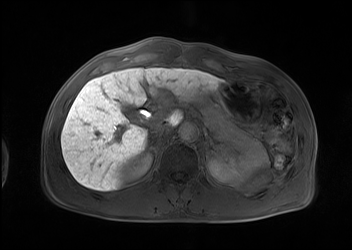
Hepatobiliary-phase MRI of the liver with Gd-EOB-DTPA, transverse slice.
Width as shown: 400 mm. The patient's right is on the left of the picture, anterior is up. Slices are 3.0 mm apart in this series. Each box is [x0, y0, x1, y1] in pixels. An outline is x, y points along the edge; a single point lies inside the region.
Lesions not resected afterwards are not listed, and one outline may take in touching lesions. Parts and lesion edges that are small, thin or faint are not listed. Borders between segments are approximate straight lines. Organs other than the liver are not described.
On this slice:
- S1: [167, 108, 183, 126]
- S3: [145, 67, 225, 108]
- S4: outline 130,67 144,68 142,86 146,94 146,100 139,107 135,106 129,108 95,79 96,77 106,73
- S7: outline 63,125 143,148 143,149 126,159 120,165 118,170 118,187 116,189 92,189 76,181 65,163 61,145 61,131
- S8: outline 93,78 129,109 124,112 124,115 130,123 141,128 144,127 147,130 147,142 143,147 64,124 74,99 84,85
- Hepatic lesion: [156, 87, 174, 108]; located in S3; longest diameter 27 mm here; darker than the surrounding parenchyma